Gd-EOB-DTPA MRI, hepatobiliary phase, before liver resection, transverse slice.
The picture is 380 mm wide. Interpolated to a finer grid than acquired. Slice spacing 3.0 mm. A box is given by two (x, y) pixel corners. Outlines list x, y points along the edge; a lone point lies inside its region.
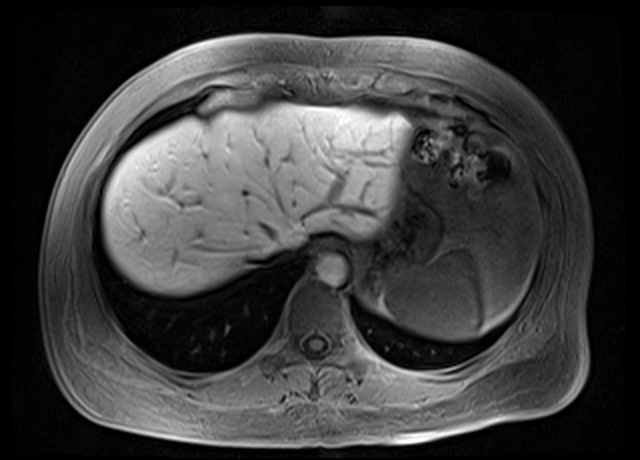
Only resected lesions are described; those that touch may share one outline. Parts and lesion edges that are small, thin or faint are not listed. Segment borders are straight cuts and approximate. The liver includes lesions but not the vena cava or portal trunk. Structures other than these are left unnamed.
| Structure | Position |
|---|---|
| liver | (104, 104)-(407, 291) |
| spleen | (384, 248)-(477, 337) |
No lesion that was later resected is cut by this slice.